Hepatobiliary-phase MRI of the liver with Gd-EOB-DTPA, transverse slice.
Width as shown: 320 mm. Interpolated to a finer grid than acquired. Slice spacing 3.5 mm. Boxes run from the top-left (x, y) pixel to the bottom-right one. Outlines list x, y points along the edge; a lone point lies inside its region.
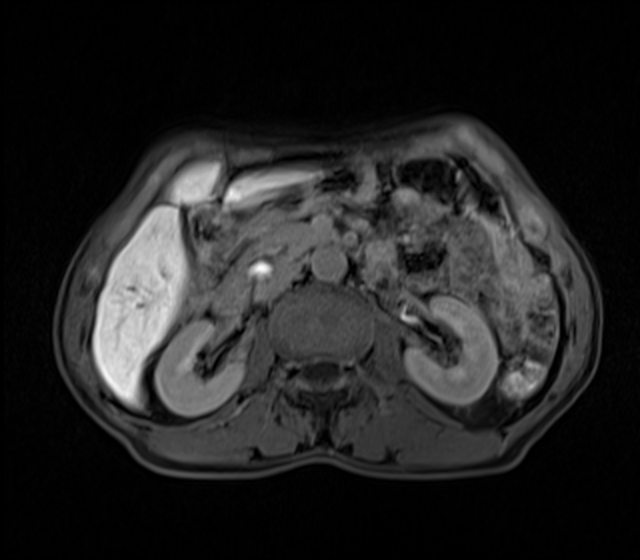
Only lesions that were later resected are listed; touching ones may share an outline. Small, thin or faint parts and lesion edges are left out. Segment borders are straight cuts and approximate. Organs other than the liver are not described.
Findings:
- Couinaud segment III: (222, 168) to (321, 201)
- Couinaud segment IV: (164, 160) to (219, 205)
- Couinaud segment V: (102, 206) to (187, 295)
- Couinaud segment VI: (94, 292) to (183, 411)
This slice passes through no resected lesion.